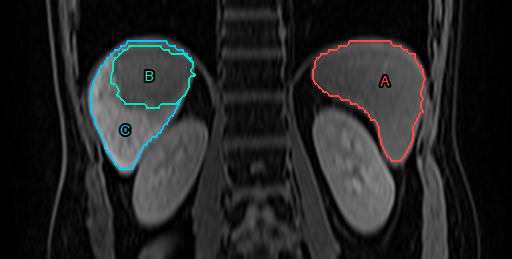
Hepatobiliary-phase MRI of the liver with Gd-EOB-DTPA, coronal reconstruction from the axial series, with lettered outlines.
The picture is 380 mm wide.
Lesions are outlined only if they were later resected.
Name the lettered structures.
A: spleen
B: lesion (later resected)
C: liver